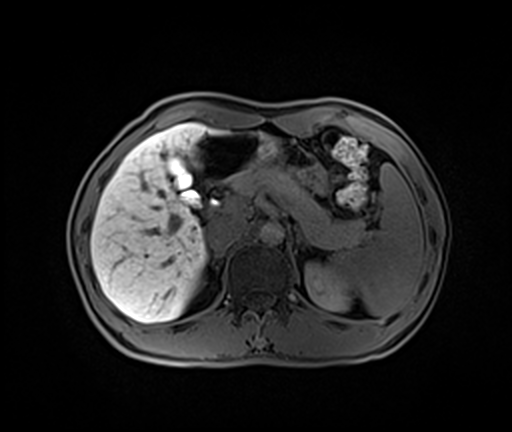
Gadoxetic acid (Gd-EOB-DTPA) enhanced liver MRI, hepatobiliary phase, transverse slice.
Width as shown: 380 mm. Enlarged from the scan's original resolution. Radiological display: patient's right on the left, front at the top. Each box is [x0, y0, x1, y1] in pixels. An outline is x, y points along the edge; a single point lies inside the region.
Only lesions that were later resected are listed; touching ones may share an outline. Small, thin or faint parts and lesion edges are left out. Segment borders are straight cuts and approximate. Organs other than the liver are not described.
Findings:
- Segment 4: [146, 122, 205, 153]
- Segment 5: [92, 142, 199, 231]
- Segment 6: [90, 232, 205, 321]
No lesion that was later resected is cut by this slice.